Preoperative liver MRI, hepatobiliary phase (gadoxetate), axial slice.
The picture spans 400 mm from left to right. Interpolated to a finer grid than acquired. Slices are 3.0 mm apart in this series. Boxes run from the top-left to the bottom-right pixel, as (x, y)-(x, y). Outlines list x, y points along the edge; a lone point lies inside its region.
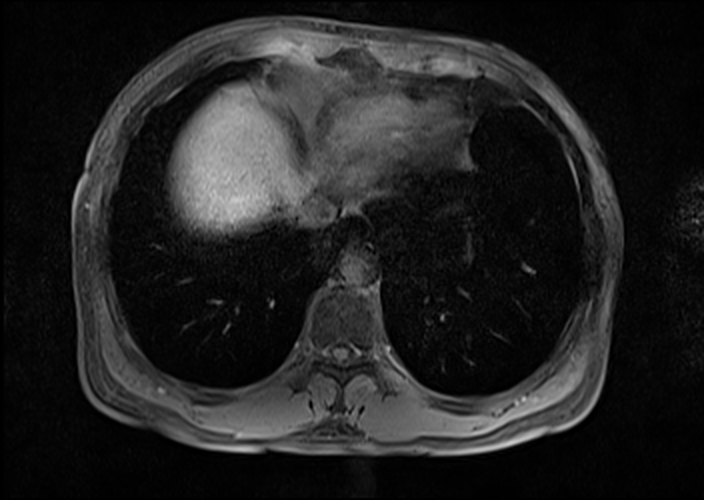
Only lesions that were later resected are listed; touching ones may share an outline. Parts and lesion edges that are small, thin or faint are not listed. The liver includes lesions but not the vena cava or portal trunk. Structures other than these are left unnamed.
Liver: (174, 86)-(309, 229).